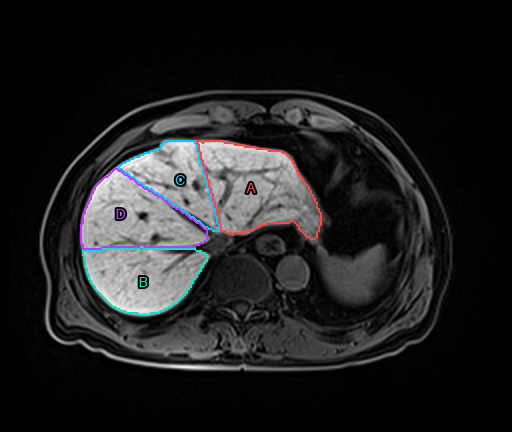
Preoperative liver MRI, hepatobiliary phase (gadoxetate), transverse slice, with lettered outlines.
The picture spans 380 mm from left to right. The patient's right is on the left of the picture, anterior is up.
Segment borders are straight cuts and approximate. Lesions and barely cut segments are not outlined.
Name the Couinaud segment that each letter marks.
A: segment 2
B: segment 7
C: segment 4
D: segment 8